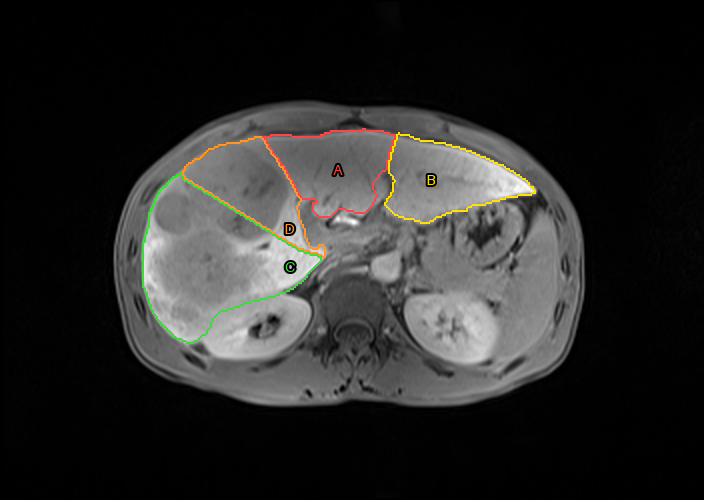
Preoperative liver MRI, hepatobiliary phase (gadoxetate), transverse slice, with regions outlined and lettered.
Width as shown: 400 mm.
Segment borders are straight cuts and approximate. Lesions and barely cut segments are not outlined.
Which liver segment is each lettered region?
A: S4
B: S3
C: S6
D: S5